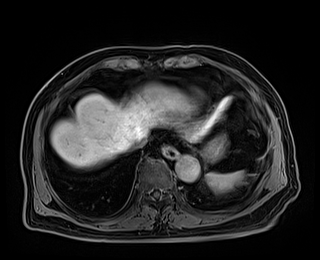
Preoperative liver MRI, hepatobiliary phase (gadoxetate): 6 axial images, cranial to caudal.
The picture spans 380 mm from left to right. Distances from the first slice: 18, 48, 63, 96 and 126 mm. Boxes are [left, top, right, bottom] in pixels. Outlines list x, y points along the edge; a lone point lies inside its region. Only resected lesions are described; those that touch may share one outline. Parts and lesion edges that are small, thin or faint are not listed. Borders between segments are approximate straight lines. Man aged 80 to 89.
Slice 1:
Cuts Couinaud segments II, IV, VII and VIII.
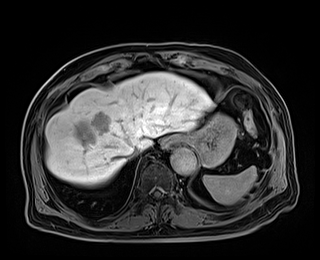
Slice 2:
Cuts Couinaud segments I, II, IV, VII and VIII. Liver lesion at [73, 112, 111, 151], in Couinaud segment VIII, 51 mm across on this slice, hypointense to the surrounding liver.
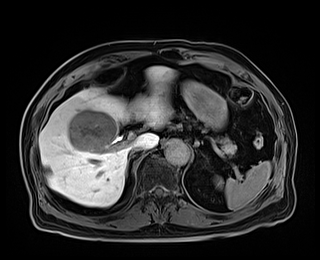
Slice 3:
Cuts Couinaud segments I, III, IV, V and VI. Liver lesion at [68, 109, 116, 153], located in Couinaud segment V, longest diameter 60 mm here, darker than the surrounding parenchyma.
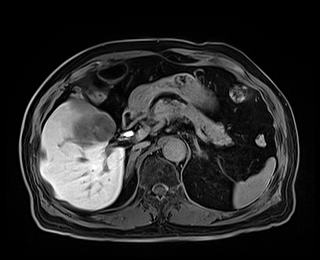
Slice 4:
Cuts Couinaud segments V and VI. Liver lesion at [73, 113, 114, 146], located in Couinaud segment V, measuring 52 mm on this slice, darker than the surrounding parenchyma.
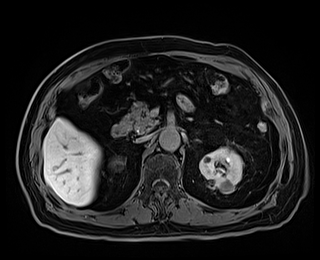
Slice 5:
Cuts Couinaud segments V and VI.
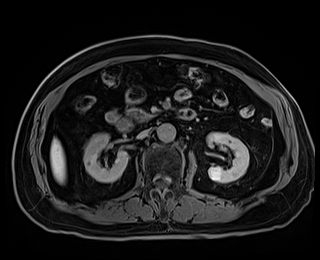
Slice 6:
Cuts the liver.
Overall: liver lesion in Couinaud segments V and VIII, up to 62 mm across; later resected. Pathology result on record: hepatocellular carcinoma.